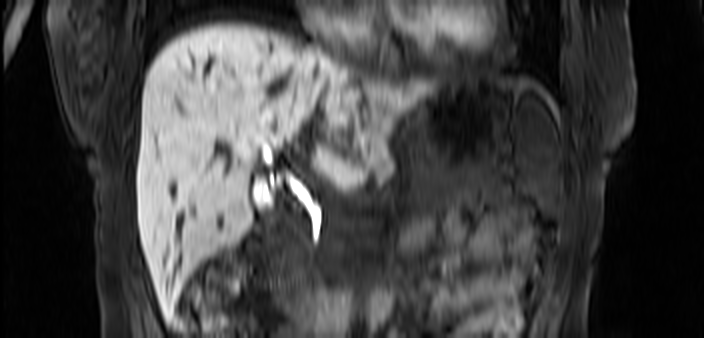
Gadoxetic acid (Gd-EOB-DTPA) enhanced liver MRI, hepatobiliary phase, coronal reformat.
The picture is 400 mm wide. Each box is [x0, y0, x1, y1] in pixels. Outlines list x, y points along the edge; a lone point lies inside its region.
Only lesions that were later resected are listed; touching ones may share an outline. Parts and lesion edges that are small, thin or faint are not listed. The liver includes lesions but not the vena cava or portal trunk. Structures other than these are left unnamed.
The liver lies at outline 213,16 268,21 361,79 434,79 437,93 397,122 389,149 397,172 386,189 368,178 372,168 358,189 333,189 312,162 314,143 328,141 316,120 303,122 286,152 261,157 247,180 253,225 195,265 166,326 136,220 144,80 165,42. The spleen lies at outline 529,95 539,101 551,122 555,143 553,162 558,173 533,173 522,157 520,112 522,101. The hepatic lesion occupies outline 340,85 368,90 365,104 373,111 403,112 389,149 397,172 386,189 368,178 372,168 353,163 352,154 342,151 338,136 320,130 326,125 320,107 330,101 314,96, longest diameter 67 mm here.